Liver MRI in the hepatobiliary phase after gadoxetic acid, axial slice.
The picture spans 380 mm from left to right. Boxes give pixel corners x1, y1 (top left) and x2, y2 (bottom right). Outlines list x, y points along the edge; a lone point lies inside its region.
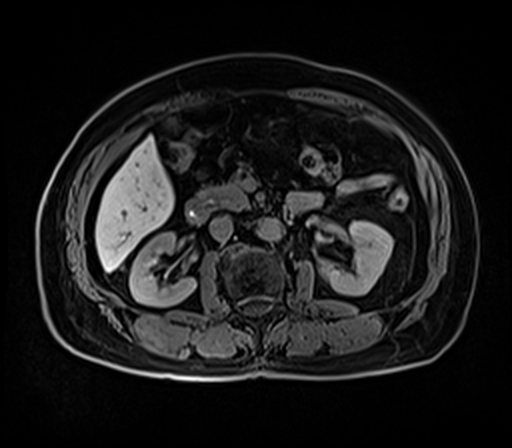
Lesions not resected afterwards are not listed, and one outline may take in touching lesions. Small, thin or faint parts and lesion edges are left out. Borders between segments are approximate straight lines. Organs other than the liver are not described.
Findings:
- Couinaud segment V: outline 148,136 153,138 157,159 173,192 171,211 162,213 100,209 102,196 110,180
- Couinaud segment VI: outline 100,210 161,212 169,215 161,225 148,231 117,267 108,271 100,261 96,245 96,220
No lesion that was later resected is cut by this slice.